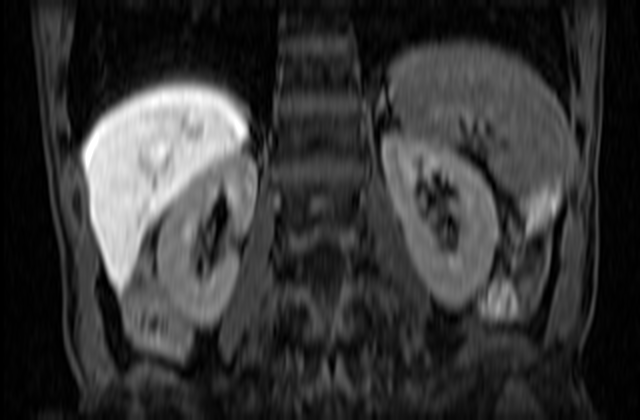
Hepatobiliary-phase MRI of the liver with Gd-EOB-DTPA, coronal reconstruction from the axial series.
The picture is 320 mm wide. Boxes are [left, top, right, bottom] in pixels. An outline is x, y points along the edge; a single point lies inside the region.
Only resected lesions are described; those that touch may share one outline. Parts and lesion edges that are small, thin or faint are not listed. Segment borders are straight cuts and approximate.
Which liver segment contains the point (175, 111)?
S7.
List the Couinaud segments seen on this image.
S6 and S7.
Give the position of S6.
Outline 90,139 243,140 234,153 203,167 165,204 153,229 143,232 145,243 139,246 131,278 120,293 108,278 102,246 90,222 88,176 80,159 84,141.
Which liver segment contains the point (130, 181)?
S6.